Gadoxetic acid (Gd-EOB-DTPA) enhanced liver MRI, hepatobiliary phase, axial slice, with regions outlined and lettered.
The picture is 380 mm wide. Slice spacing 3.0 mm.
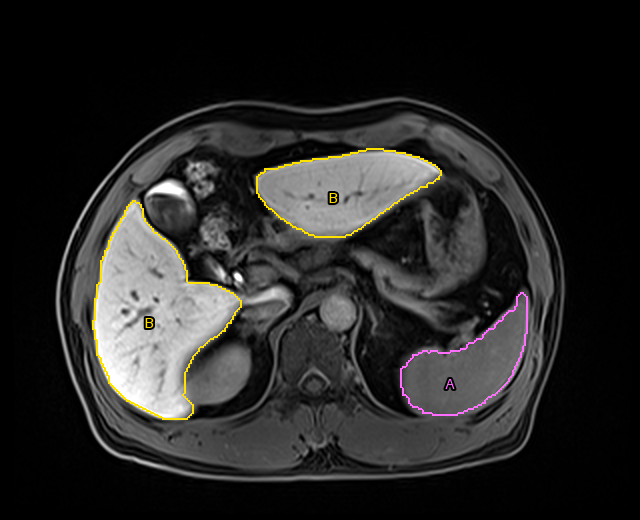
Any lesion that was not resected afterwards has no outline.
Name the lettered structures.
A: spleen
B: liver